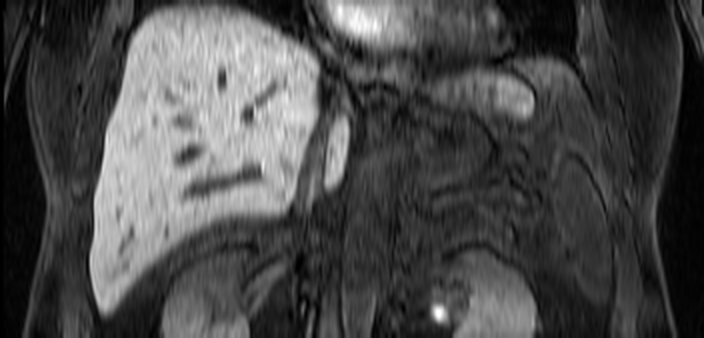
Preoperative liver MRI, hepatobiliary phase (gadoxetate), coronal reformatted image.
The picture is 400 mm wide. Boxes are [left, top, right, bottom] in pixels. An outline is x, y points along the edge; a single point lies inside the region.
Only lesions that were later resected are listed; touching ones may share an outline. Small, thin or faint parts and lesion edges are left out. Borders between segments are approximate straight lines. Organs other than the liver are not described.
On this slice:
- S1: (339, 133)
- S2: (513, 99)
- S5: (144, 202)
- S8: (199, 78)